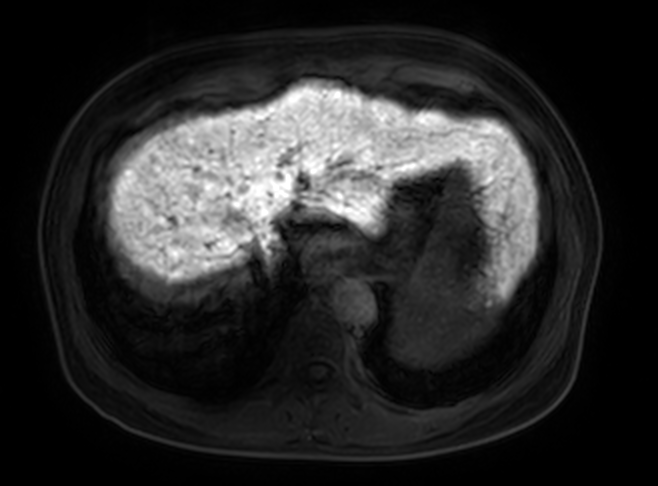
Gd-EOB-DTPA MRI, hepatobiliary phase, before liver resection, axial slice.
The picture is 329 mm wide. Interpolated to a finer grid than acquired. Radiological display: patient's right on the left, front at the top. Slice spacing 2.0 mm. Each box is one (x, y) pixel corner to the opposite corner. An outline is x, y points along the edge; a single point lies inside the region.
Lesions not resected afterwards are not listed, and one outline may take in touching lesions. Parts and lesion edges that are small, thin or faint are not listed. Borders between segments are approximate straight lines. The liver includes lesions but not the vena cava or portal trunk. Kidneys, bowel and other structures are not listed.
The liver occupies outline 306,78 329,78 408,110 495,118 513,130 537,182 537,257 505,303 490,297 488,244 459,165 394,181 381,237 327,217 280,223 275,263 260,261 252,239 241,248 249,263 193,285 152,283 116,259 108,172 134,136 188,114 253,110. Spleen: outline 432,240 459,258 465,297 485,312 487,329 467,347 441,359 416,361 394,345 392,324 396,308.